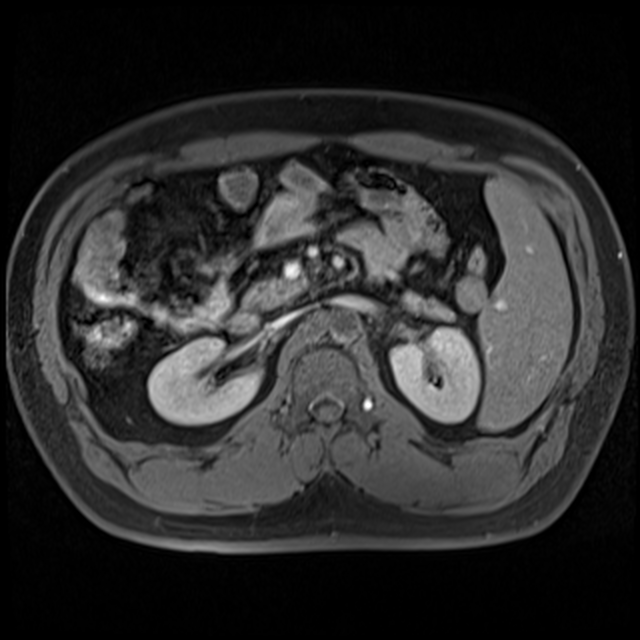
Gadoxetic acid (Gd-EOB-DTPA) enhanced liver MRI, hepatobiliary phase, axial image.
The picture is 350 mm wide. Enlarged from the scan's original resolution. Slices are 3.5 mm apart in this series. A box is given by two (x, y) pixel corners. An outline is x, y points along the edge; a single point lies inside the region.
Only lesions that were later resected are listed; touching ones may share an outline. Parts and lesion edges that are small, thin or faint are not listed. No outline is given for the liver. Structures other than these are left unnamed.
Spleen: (478, 180)-(571, 433). The right back muscle group (paraspinal) lies at (124, 428)-(317, 515). The left back muscle group (paraspinal) lies at (334, 434)-(531, 515).